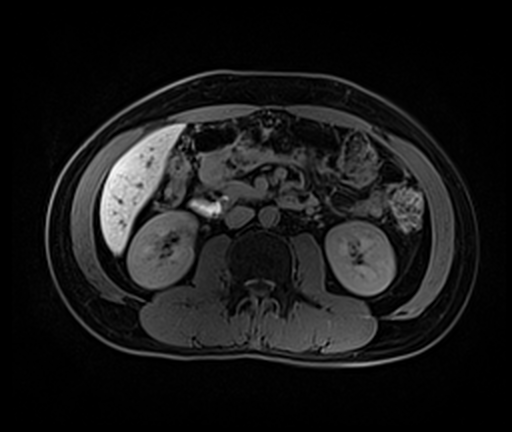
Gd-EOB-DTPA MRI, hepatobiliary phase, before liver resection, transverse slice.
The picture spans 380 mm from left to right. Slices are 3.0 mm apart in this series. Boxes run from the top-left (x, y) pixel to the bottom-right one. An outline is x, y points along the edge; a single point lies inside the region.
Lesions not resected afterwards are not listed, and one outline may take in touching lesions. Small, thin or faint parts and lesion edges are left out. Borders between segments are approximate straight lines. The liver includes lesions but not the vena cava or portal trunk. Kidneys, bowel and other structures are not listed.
{"liver": "outline 174,124 179,124 181,131 167,152 159,181 133,216 125,245 116,253 110,249 100,221 100,204 106,180 114,164 128,150 146,136", "right paraspinal musculature": "(140, 304) to (249, 345)", "left paraspinal musculature": "(262, 304) to (377, 351)"}